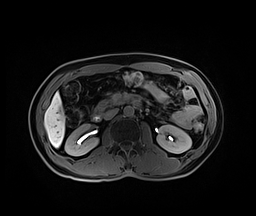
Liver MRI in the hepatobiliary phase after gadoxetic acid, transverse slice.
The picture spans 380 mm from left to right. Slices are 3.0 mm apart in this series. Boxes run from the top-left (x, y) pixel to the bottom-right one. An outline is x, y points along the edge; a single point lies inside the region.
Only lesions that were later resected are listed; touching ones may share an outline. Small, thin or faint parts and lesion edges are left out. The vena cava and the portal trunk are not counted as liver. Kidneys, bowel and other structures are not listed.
The liver occupies (45, 92) to (64, 147). The right paraspinal muscle group lies at (73, 153) to (123, 173). The left paraspinal muscle group occupies (131, 151) to (179, 173).
This slice passes through no resected lesion.